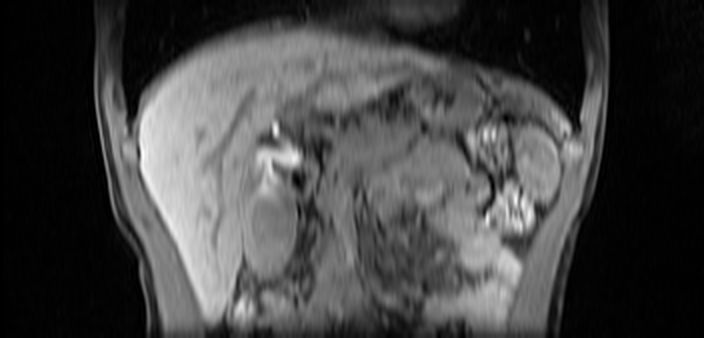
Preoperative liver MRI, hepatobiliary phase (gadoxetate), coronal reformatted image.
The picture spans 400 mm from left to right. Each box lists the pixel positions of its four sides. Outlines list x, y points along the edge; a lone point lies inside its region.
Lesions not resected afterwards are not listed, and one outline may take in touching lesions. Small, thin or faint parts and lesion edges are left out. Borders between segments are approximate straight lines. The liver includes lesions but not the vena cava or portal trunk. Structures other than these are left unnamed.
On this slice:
- Liver: outline (245, 26) (324, 32) (353, 48) (401, 48) (427, 61) (415, 62) (410, 73) (387, 83) (372, 99) (355, 99) (336, 110) (324, 105) (295, 110) (280, 136) (253, 138) (267, 146) (257, 147) (239, 165) (231, 196) (243, 244) (231, 281) (235, 289) (223, 315) (208, 320) (142, 172) (142, 96) (196, 48) (208, 48)
- Spleen: left=520, top=132, right=557, bottom=194
No lesion that was later resected is cut by this slice.